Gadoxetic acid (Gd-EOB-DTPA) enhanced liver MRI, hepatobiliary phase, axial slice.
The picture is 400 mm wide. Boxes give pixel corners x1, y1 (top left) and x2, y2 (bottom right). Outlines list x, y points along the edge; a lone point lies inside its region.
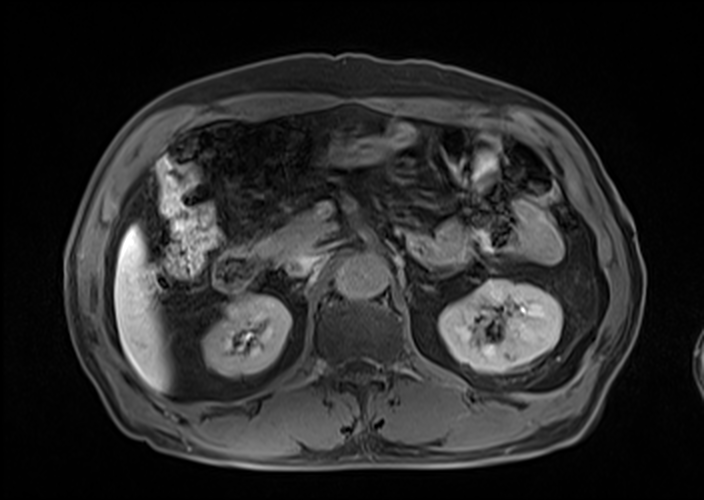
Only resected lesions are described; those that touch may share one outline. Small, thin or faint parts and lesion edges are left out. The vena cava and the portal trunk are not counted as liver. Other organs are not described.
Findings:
- Liver: outline 130,230 137,232 143,248 147,303 159,326 167,362 169,381 163,389 152,387 138,373 124,351 118,331 114,282 118,254
- Right paraspinal muscle group: outline 302,392 315,392 326,402 344,396 355,400 359,417 339,428 345,436 343,443 333,449 298,447 297,453 244,453 210,447 200,433 206,420 255,418 270,398
- Left paraspinal muscle group: outline 402,386 441,390 468,404 503,404 519,408 527,414 525,429 507,443 471,449 434,449 440,444 406,445 390,441 382,435 384,422 372,419 370,404 382,394
This slice passes through no resected lesion.